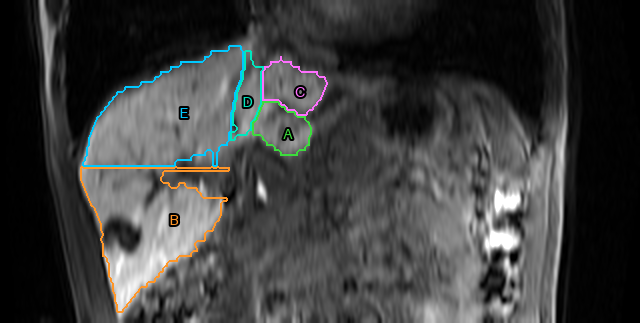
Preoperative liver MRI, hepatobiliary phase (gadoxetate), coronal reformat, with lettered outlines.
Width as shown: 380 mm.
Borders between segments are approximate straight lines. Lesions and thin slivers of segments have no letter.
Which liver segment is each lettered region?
A: segment 1
B: segment 5
C: segment 2
D: segment 4
E: segment 8